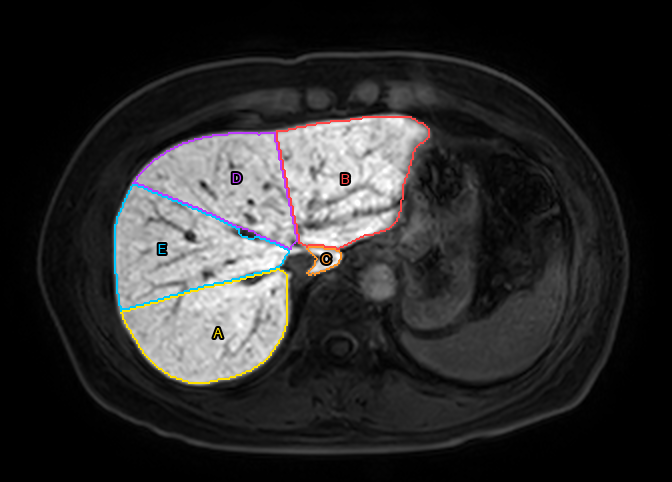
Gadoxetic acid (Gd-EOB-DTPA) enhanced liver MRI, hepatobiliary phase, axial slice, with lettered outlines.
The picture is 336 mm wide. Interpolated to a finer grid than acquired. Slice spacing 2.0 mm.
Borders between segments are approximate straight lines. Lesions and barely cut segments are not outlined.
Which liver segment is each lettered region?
A: Couinaud segment VII
B: Couinaud segment II
C: Couinaud segment I
D: Couinaud segment IV
E: Couinaud segment VIII